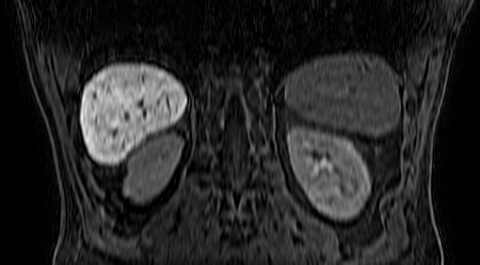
Hepatobiliary-phase MRI of the liver with Gd-EOB-DTPA, coronal reformatted image.
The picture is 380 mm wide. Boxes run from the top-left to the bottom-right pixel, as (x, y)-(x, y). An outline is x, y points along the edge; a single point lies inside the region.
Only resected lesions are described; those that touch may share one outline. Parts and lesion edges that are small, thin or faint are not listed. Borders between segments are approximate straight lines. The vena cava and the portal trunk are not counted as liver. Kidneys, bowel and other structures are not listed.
The liver occupies (80, 63)-(185, 163). Spleen: (285, 53)-(399, 135).